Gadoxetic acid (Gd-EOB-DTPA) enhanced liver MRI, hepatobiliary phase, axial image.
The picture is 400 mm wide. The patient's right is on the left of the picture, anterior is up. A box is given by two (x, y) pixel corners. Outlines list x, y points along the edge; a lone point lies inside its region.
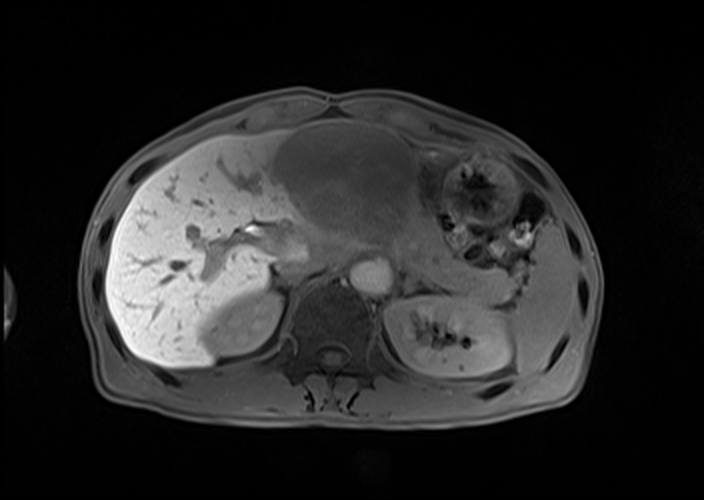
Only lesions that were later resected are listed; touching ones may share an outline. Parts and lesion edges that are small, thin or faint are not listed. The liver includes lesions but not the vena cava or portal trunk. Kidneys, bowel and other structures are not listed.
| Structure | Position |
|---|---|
| liver | box (106, 118)-(423, 367) and point (294, 248) |
| spleen | (512, 228)-(565, 363) |
| focal liver lesion | (272, 122)-(421, 243); measuring 89 mm on this slice; darker than the surrounding parenchyma |